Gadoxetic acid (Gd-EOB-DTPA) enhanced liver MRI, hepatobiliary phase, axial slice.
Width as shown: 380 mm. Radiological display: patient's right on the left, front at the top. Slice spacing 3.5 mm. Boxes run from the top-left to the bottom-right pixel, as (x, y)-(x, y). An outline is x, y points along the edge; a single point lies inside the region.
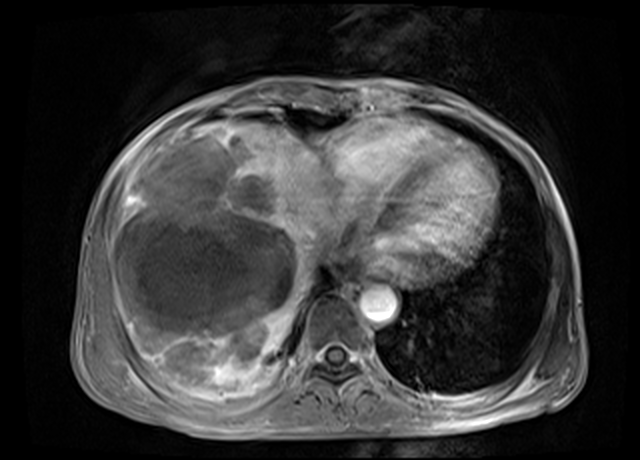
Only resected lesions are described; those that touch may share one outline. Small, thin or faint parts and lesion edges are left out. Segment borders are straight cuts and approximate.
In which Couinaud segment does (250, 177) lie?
Segment VIII.
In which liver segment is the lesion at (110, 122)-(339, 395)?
Segments VII and VIII.
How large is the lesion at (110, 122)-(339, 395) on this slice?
About 167 mm.
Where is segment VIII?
Outline (234, 120) (261, 120) (275, 124) (319, 156) (321, 167) (339, 184) (339, 199) (333, 208) (329, 235) (112, 227) (122, 192) (134, 170) (154, 150) (192, 128).
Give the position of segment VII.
Outline (112, 228) (327, 236) (325, 249) (313, 268) (313, 283) (271, 356) (271, 361) (279, 364) (277, 375) (263, 385) (254, 385) (249, 393) (200, 395) (176, 389) (148, 369) (134, 351) (114, 301) (110, 279).
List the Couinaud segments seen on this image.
Segments VII and VIII.
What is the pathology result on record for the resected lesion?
Hepatic metastasis.